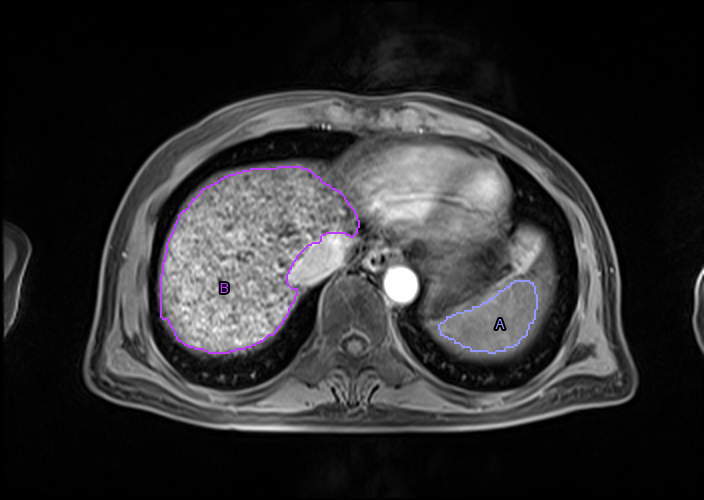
Gd-EOB-DTPA MRI, hepatobiliary phase, before liver resection, transverse slice, with regions outlined and lettered.
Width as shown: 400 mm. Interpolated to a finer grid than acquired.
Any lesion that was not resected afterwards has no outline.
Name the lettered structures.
A: spleen
B: liver